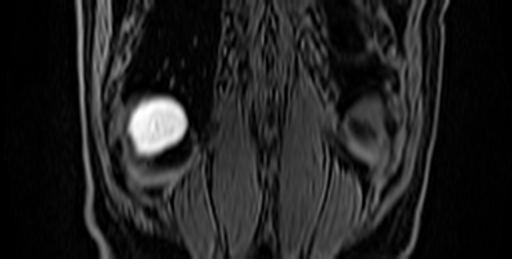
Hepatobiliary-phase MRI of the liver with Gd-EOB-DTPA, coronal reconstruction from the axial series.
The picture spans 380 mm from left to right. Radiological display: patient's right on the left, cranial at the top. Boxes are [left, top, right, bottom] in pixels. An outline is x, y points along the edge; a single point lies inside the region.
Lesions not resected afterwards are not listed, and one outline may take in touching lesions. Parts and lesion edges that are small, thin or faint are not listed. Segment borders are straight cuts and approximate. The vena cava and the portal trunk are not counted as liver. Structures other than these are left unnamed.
The liver lies at [126, 97, 189, 149].
No lesion that was later resected is cut by this slice.